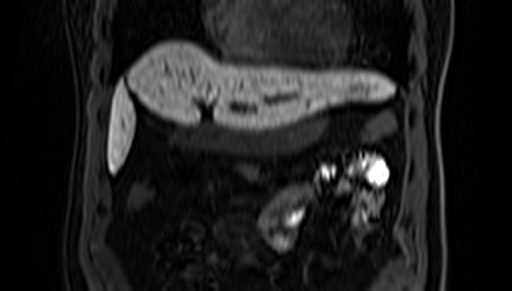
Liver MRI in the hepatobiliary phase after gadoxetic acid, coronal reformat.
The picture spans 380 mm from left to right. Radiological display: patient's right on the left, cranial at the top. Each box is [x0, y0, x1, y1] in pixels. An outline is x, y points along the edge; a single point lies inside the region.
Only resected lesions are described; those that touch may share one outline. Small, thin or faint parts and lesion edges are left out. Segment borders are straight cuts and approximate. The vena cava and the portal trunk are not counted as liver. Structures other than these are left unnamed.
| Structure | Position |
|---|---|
| liver | outline 165,40 186,40 219,65 377,73 393,91 382,100 327,104 281,128 242,132 216,124 212,100 201,102 195,124 180,124 149,108 128,84 135,114 133,136 121,164 112,172 108,134 116,86 121,81 127,85 140,57 |